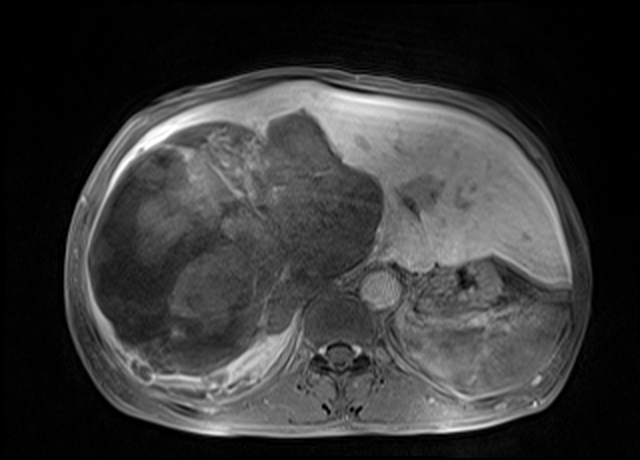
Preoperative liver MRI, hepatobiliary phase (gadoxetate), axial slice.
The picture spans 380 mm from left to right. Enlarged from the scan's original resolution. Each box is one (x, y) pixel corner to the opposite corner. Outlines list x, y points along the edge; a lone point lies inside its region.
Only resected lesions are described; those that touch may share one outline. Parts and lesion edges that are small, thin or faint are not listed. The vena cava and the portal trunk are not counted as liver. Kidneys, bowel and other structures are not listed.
Located structures:
- Liver: (84, 80) to (569, 385)
- Spleen: (430, 304) to (569, 391)
- Lesion: (88, 108) to (383, 377); longest diameter 185 mm here; hypointense relative to the liver